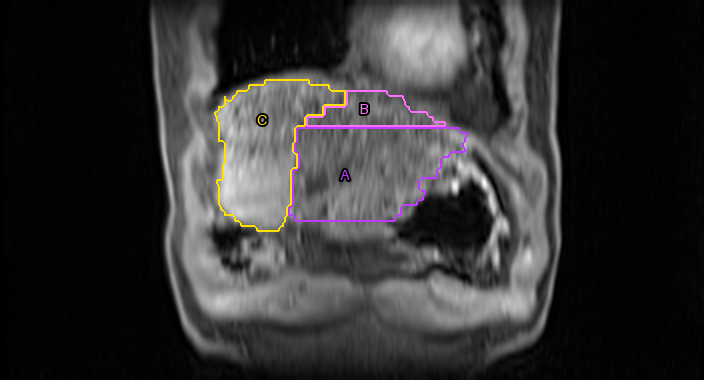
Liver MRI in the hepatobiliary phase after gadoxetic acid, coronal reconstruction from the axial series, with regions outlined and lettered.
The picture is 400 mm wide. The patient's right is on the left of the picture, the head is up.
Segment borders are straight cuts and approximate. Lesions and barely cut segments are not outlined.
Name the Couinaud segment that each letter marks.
A: S3
B: S2
C: S4